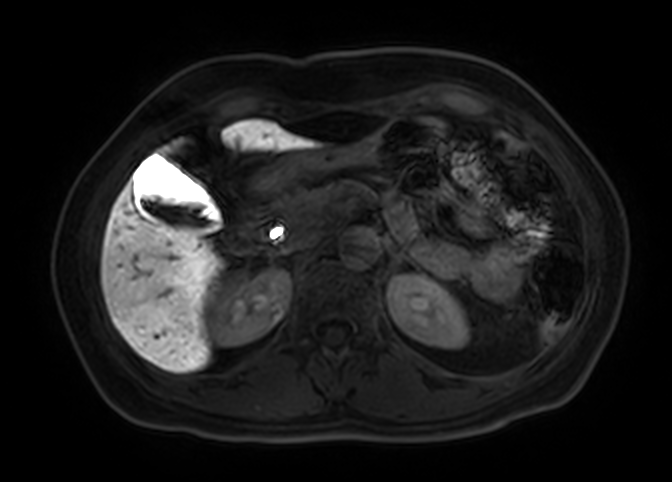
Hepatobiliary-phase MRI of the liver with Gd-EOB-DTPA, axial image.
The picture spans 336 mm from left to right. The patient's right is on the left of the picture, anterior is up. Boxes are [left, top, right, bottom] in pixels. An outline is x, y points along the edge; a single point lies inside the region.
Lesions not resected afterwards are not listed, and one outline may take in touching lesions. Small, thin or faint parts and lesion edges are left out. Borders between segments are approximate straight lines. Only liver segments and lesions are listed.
Segment III occupies outline 244,120 265,120 266,122 273,122 282,130 294,136 299,136 304,140 309,140 311,145 309,147 292,147 291,149 262,149 261,147 240,147 239,145 230,145 224,139 224,130. Segment V lies at outline 126,184 131,186 135,215 144,224 187,232 209,242 219,256 219,269 209,275 102,281 104,240 112,210. Segment VI: outline 184,276 209,276 199,312 207,359 195,369 174,371 150,361 130,345 112,317 102,282.
This slice passes through no resected lesion.